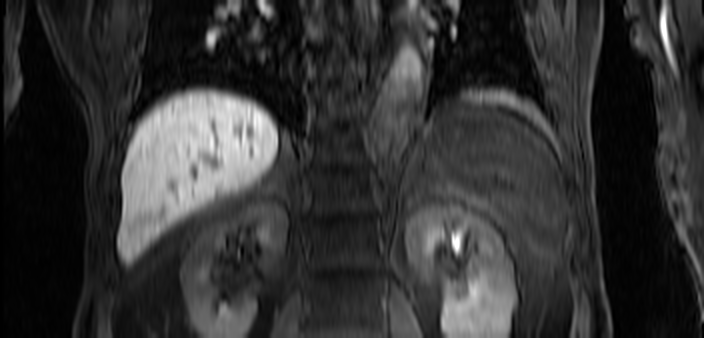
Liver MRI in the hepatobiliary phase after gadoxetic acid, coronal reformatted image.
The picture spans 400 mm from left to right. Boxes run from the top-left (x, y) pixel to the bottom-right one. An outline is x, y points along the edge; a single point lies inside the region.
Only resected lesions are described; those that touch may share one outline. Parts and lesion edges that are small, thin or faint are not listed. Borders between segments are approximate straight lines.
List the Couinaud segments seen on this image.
Segments II, VI and VII.
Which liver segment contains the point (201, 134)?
Segment VII (right posterior section, superior).
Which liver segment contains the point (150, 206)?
Segment VI (right posterior section, inferior).